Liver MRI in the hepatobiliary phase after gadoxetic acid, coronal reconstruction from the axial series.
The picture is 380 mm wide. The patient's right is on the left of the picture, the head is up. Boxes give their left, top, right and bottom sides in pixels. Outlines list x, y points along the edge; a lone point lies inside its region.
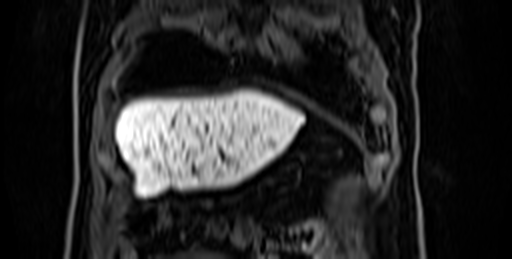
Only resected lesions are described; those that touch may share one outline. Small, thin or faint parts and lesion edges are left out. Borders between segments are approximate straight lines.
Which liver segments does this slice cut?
S2, S3 and S4.
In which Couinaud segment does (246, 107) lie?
S2.
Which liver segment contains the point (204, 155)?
S3.
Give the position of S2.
Outline (239, 89) (256, 89) (259, 93) (276, 97) (290, 109) (298, 109) (303, 114) (301, 124) (182, 124) (202, 97) (222, 97) (225, 93) (236, 93).
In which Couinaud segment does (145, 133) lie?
S4.
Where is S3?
Outline (179, 125) (296, 125) (297, 128) (291, 140) (276, 157) (234, 185) (197, 185) (195, 189) (178, 189) (172, 184) (174, 154) (170, 150).